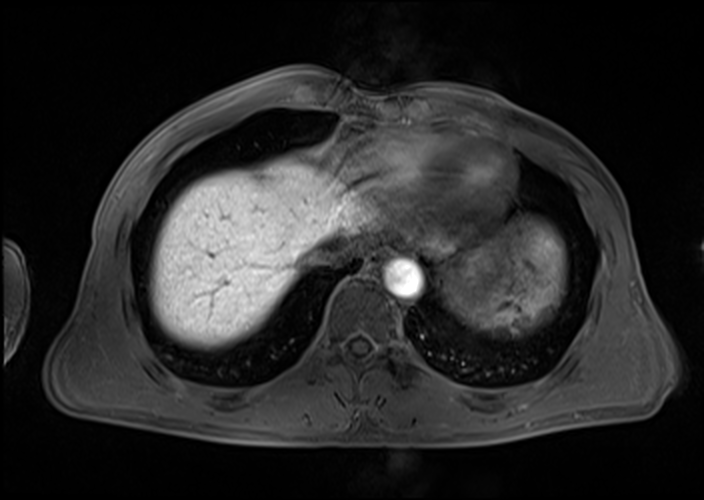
Gd-EOB-DTPA MRI, hepatobiliary phase, before liver resection, axial image.
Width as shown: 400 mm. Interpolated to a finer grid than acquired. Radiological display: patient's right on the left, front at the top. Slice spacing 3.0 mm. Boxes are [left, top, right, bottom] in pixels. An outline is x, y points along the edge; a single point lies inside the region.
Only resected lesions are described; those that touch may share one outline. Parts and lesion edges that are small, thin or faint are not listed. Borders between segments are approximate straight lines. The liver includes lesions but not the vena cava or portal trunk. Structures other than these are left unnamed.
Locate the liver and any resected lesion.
The liver occupies [150, 164, 379, 343].